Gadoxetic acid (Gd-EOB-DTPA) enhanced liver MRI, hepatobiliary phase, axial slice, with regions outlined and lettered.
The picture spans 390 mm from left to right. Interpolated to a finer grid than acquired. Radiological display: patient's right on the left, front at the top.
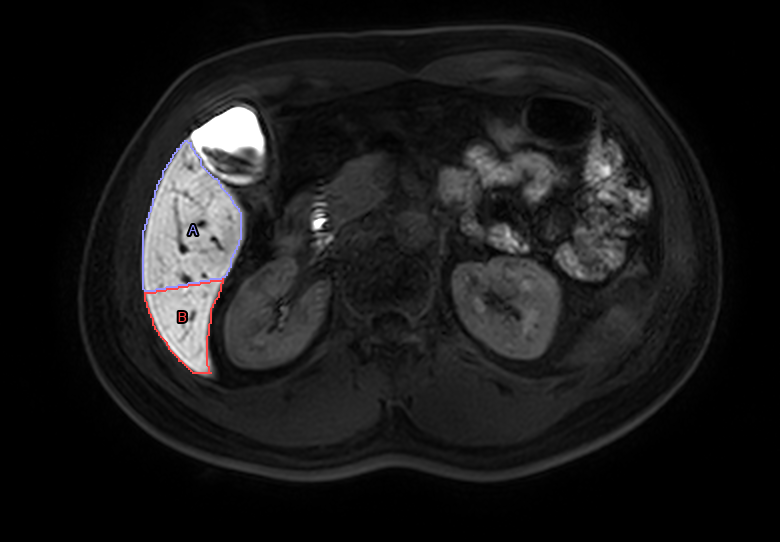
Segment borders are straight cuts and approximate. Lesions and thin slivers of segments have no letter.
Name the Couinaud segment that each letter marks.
A: segment 5
B: segment 6